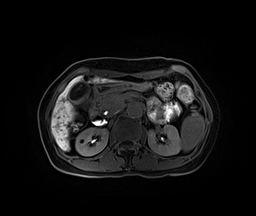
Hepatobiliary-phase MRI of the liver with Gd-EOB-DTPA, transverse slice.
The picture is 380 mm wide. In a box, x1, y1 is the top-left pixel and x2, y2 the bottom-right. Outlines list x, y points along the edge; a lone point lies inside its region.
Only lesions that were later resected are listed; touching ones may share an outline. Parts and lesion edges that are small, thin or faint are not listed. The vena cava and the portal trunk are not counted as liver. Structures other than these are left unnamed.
The liver lies at outline 81,75 82,75 82,77 78,79 69,90 66,92 66,99 72,106 73,115 71,119 65,125 67,131 66,139 68,143 68,148 63,149 57,143 52,132 53,111 59,94 67,89 67,85 68,85 73,79. The spleen lies at x1=182 y1=116 x2=202 y2=149. The right paraspinal musculature lies at x1=73 y1=151 x2=124 y2=171. The left paraspinal musculature lies at outline 144,152 152,159 154,159 158,162 182,158 182,161 179,164 169,167 138,169 133,164 133,157 135,155 138,155 138,158 141,159 142,154.